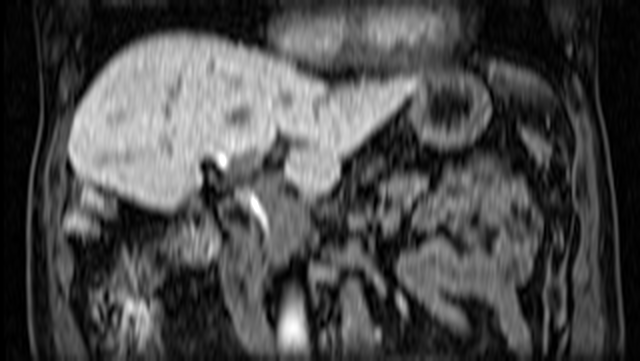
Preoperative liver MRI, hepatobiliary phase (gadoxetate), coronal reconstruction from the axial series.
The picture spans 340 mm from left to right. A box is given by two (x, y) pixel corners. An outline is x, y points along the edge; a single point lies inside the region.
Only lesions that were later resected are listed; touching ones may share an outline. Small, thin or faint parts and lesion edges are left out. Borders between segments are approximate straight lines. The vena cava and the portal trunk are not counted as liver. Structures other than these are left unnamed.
The liver is seen at (66, 34)-(419, 213).
No lesion that was later resected is cut by this slice.